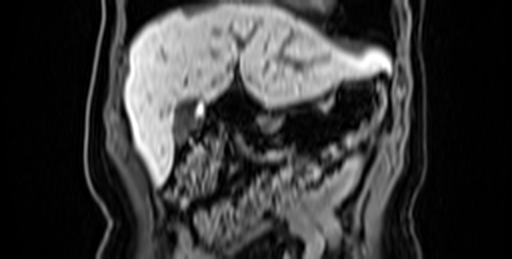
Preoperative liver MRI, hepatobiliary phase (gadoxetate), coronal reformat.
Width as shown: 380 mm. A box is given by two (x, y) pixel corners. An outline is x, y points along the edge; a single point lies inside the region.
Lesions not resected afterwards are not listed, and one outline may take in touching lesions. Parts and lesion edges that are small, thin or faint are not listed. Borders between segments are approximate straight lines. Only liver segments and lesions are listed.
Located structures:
- Segment II: outline (236, 4) (272, 4) (275, 8) (282, 8) (285, 12) (290, 12) (292, 16) (296, 16) (298, 20) (304, 20) (306, 24) (310, 24) (316, 32) (320, 32) (335, 47) (236, 48) (236, 37) (238, 35) (238, 9)
- Segment III: outline (335, 48) (343, 49) (353, 57) (364, 57) (370, 49) (377, 49) (389, 63) (386, 68) (378, 68) (368, 76) (339, 80) (318, 96) (293, 100) (291, 104) (273, 104) (271, 108) (246, 87) (236, 51)
- Segment IV: outline (209, 4) (235, 4) (237, 59) (227, 87) (207, 100) (204, 96) (186, 96) (184, 69) (192, 47) (192, 12) (206, 8)
- Segment V: outline (130, 73) (183, 73) (185, 78) (185, 96) (177, 102) (173, 114) (173, 160) (167, 176) (162, 181) (154, 180) (148, 163) (134, 140) (134, 130) (124, 99) (124, 90)
- Segment VIII: outline (175, 8) (184, 16) (189, 16) (191, 12) (193, 17) (189, 29) (191, 47) (183, 72) (130, 72) (130, 49) (138, 33) (147, 24)